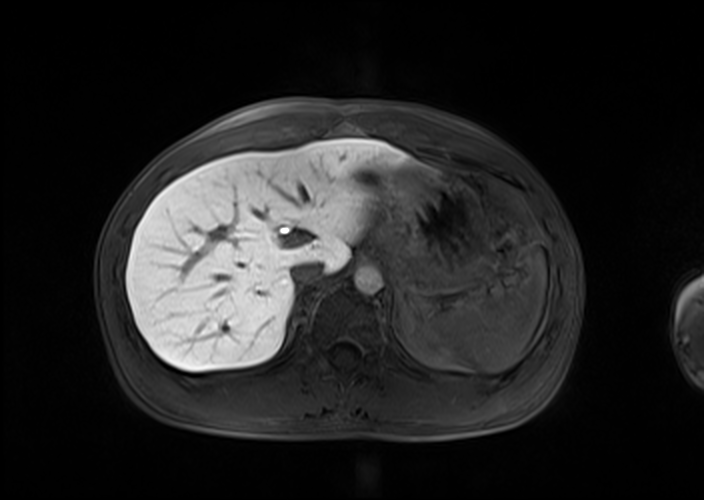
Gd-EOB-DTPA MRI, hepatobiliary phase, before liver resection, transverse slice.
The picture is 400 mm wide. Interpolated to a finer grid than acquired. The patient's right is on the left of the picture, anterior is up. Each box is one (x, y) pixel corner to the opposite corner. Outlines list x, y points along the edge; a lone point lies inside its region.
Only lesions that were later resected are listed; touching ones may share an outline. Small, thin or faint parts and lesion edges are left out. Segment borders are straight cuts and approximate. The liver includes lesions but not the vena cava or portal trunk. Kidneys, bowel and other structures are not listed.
Liver: (126, 138) to (429, 373). The spleen is seen at outline 528,272 543,274 543,297 539,298 535,327 511,361 484,367 438,341 432,329 434,318 487,312 511,294. The liver lesion lies at (390, 166) to (429, 197), located in Couinaud segment III, 24 mm across on this slice, darker than the surrounding parenchyma.